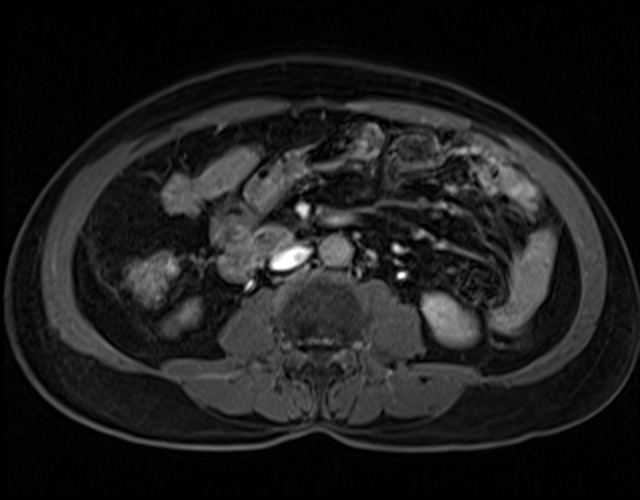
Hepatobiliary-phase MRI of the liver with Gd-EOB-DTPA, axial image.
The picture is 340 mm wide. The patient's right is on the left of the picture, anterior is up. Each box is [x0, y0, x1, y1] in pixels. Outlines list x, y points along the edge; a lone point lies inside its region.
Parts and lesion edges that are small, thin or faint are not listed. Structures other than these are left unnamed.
The right back muscle group (paraspinal) is seen at outline 250,372 273,372 299,382 307,394 307,411 302,409 295,419 270,419 255,407 245,413 224,413 213,405 202,405 186,391 186,380 194,376 231,384. The left back muscle group (paraspinal) is seen at outline 398,368 411,370 422,384 461,382 463,389 441,411 428,411 415,417 392,415 382,407 375,419 350,423 330,411 328,392 334,382 363,374 368,386 377,386 385,384.